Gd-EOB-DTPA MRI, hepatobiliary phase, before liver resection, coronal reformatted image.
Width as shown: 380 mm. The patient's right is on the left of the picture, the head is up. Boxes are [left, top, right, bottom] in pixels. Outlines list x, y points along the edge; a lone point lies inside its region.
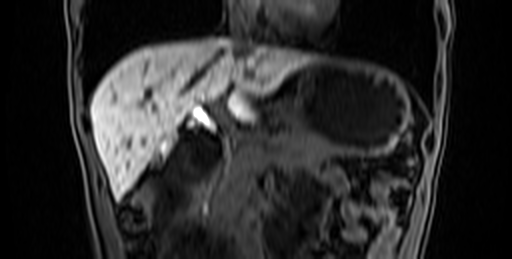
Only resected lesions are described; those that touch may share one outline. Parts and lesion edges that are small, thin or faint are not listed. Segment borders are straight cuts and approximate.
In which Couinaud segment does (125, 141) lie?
Segment V.
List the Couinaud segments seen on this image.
Segments I, II, IV, V and VIII.